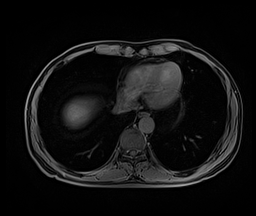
Hepatobiliary-phase MRI of the liver with Gd-EOB-DTPA: 9 axial slices through the liver, ordered from head to feet.
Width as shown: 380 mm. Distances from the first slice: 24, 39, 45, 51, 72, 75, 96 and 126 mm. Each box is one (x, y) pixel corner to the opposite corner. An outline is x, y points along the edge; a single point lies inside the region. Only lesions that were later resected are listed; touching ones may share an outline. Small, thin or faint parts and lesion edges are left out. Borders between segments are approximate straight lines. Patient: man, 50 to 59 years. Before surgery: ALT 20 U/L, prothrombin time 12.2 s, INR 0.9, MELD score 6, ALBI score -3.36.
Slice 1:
Cuts segment VIII.
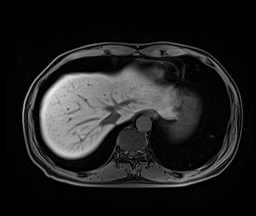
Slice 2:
Cuts segments I, II, IV, VII and VIII.
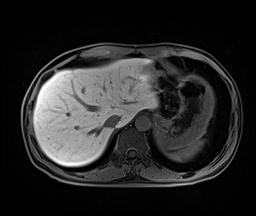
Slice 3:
Cuts segments I, II, IV, VII and VIII.
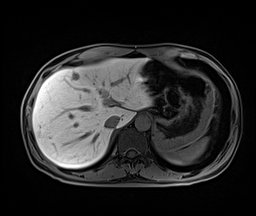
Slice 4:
Cuts segments I, II, IV, VII and VIII. Hepatic lesion 1 at (36, 131) to (41, 136), in segment VIII, 9 mm across on this slice. Hepatic lesion 2 at (72, 72) to (79, 80), located in segment IV, measuring 14 mm on this slice, hypointense relative to the liver.
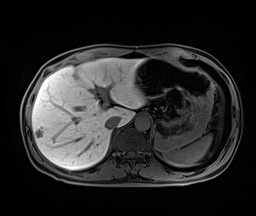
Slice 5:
Cuts segments I, III, IV, VII and VIII. Hepatic lesion 1 at (35, 128) to (42, 138), lying in segment VIII, measuring 16 mm on this slice, darker than the surrounding parenchyma. Hepatic lesion 2 at (72, 72) to (79, 79), in segment IV, 13 mm across on this slice, hypointense to the surrounding liver.
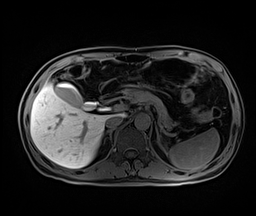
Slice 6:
Cuts segments V and VI.
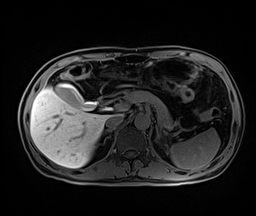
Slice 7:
Cuts segments V and VI.
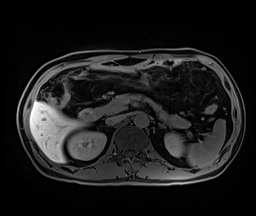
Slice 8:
Cuts segments V and VI.
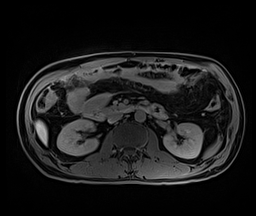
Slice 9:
Cuts the liver.
Summary: hepatic lesion 1 in segment VIII with extension into segment V, up to 16 mm across; hepatic lesion 2 in segment IV, up to 14 mm across; later resected. Histology of the resected specimen: hepatic metastasis.
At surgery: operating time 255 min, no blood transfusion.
No post-hepatectomy liver failure of grade B or C was recorded.